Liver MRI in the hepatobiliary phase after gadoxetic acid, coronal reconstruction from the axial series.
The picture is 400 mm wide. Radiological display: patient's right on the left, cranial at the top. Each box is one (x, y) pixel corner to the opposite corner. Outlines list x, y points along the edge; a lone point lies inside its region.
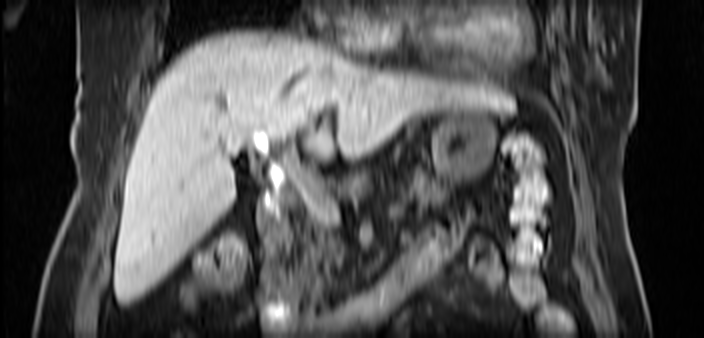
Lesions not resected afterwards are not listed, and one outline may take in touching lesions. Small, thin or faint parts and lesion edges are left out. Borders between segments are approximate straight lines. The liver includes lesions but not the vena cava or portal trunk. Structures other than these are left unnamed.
Located structures:
- Liver: outline 251,32 322,42 339,63 375,74 480,79 514,95 515,109 499,115 445,105 407,115 367,157 344,157 336,110 327,117 335,157 306,151 320,120 296,136 241,147 229,159 235,199 225,215 155,289 119,305 114,270 124,186 152,91 199,42